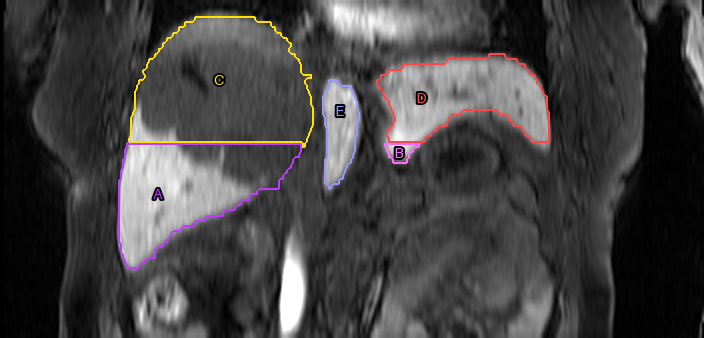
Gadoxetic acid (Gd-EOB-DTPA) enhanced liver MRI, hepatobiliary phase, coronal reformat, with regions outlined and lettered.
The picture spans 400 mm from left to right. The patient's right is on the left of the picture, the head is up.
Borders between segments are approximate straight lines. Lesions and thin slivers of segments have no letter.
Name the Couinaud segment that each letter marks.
A: Couinaud segment VI
B: Couinaud segment III
C: Couinaud segment VII
D: Couinaud segment II
E: Couinaud segment I